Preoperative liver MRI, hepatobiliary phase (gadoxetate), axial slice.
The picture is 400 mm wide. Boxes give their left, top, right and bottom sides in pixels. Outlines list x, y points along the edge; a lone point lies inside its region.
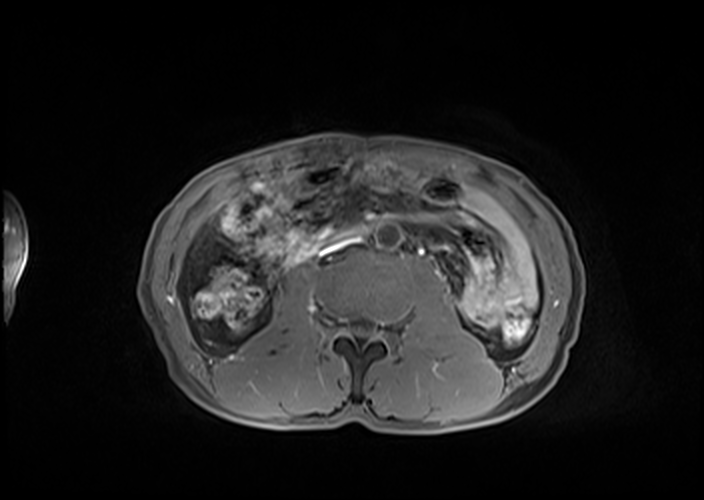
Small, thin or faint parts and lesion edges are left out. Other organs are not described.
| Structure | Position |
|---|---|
| right paraspinal musculature | left=216, top=332, right=347, bottom=417 |
| left paraspinal musculature | left=366, top=340, right=499, bottom=419 |